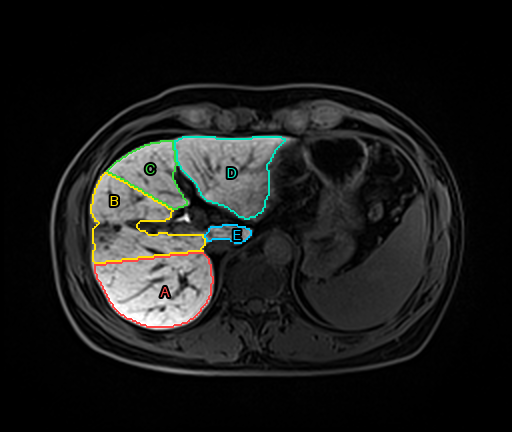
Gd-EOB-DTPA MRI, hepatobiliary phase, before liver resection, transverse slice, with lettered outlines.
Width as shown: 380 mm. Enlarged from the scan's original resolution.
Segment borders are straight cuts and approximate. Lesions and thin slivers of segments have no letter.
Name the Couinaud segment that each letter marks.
A: segment 7
B: segment 8
C: segment 4
D: segment 3
E: segment 1